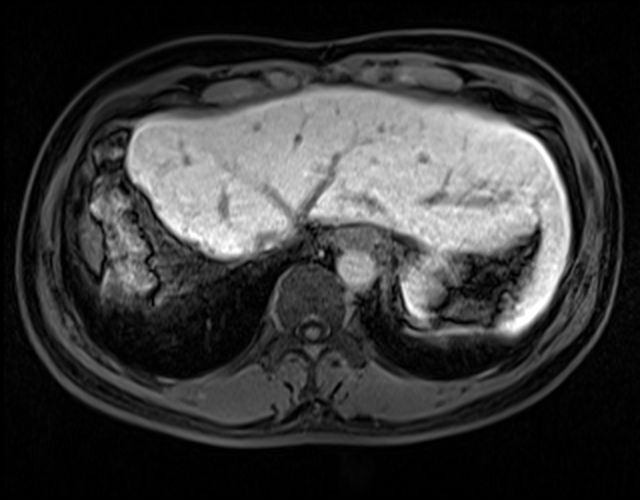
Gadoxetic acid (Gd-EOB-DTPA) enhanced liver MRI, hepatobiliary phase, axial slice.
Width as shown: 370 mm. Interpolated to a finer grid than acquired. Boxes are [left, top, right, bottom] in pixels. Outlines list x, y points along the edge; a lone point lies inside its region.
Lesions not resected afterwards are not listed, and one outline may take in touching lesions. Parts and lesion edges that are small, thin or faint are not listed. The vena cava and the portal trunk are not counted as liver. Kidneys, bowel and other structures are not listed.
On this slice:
- Liver: outline 328,88 451,106 509,124 537,140 557,172 567,216 567,253 547,299 530,303 546,241 541,219 523,239 495,251 438,253 417,235 391,225 304,213 281,233 258,239 249,251 216,255 180,237 130,175 130,144 148,118 209,118
No resected lesion lies on this slice.